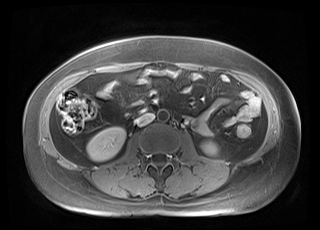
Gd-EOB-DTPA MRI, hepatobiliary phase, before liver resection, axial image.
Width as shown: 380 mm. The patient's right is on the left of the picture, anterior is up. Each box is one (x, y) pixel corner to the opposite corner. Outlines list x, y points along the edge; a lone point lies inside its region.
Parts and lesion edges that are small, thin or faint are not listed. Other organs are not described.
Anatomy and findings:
- Right back muscle group (paraspinal): (92, 164) to (155, 197)
- Left back muscle group (paraspinal): (166, 163) to (228, 197)